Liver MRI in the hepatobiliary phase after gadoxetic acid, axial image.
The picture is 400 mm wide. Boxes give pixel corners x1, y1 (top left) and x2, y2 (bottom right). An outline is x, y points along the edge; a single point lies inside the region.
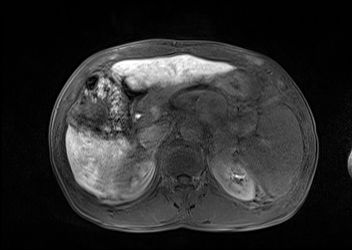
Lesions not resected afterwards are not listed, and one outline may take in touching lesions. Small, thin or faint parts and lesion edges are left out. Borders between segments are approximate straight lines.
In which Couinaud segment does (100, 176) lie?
Segment VI.
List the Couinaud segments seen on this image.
Segments III, V and VI.
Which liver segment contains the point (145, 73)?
Segment III.